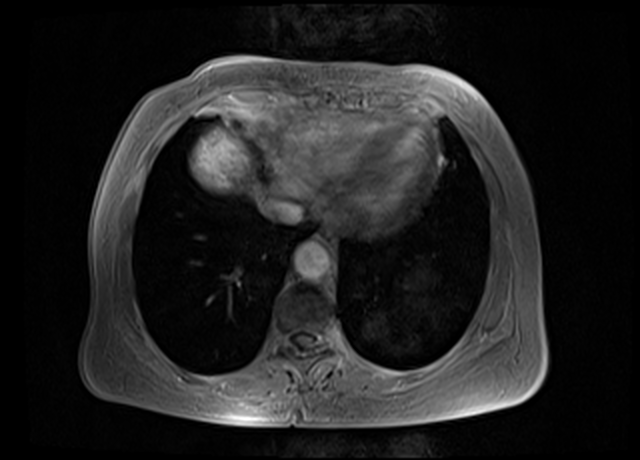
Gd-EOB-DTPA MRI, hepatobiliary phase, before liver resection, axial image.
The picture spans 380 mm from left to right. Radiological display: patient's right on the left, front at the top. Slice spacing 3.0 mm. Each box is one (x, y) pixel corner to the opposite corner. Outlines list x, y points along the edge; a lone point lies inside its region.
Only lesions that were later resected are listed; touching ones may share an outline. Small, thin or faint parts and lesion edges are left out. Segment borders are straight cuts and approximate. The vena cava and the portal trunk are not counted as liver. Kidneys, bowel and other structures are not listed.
The liver occupies outline 214,132 225,134 235,140 245,154 243,173 235,179 230,179 223,187 206,185 194,169 198,146.